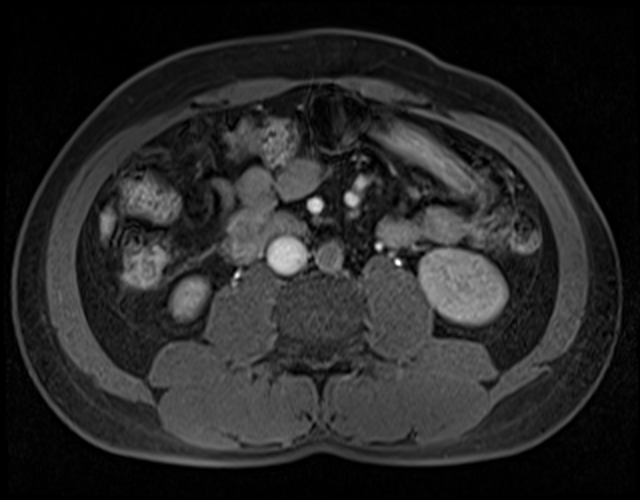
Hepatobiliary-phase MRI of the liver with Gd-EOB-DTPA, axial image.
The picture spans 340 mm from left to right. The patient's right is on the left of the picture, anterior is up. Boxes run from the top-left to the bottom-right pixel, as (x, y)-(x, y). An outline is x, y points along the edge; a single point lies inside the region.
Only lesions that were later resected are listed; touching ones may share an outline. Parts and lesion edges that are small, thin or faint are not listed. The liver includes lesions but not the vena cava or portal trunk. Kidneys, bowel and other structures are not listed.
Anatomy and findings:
- Right paraspinal musculature: (162, 376)-(311, 443)
- Left paraspinal musculature: (328, 368)-(487, 443)
No resected lesion lies on this slice.